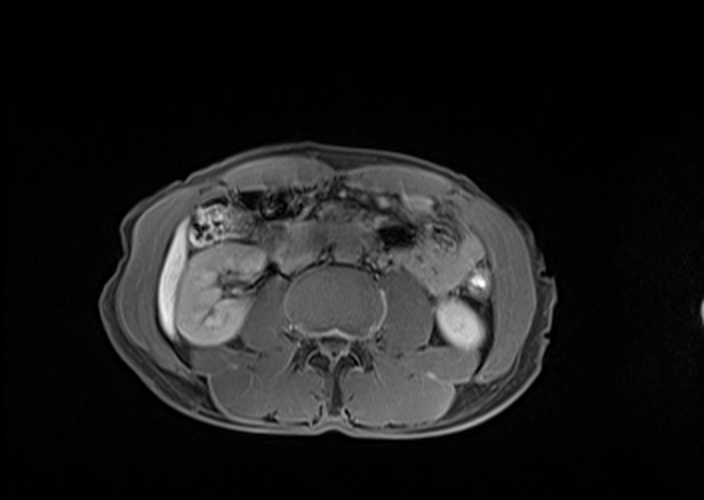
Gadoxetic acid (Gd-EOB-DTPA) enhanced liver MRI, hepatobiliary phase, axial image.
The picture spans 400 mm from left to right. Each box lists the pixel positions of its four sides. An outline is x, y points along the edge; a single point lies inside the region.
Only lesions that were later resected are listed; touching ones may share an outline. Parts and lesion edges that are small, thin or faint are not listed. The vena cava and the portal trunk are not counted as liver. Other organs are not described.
Liver: outline (180, 228) (183, 228) (183, 237) (185, 238) (185, 257) (179, 268) (175, 289) (173, 290) (173, 313) (171, 314) (173, 325) (171, 331) (168, 331) (164, 327) (162, 312) (160, 311) (160, 282) (162, 281) (162, 274) (166, 267) (170, 248). The right back muscle group (paraspinal) lies at (274, 388). Left back muscle group (paraspinal): left=346, top=354, right=453, bottom=425.
This slice passes through no resected lesion.